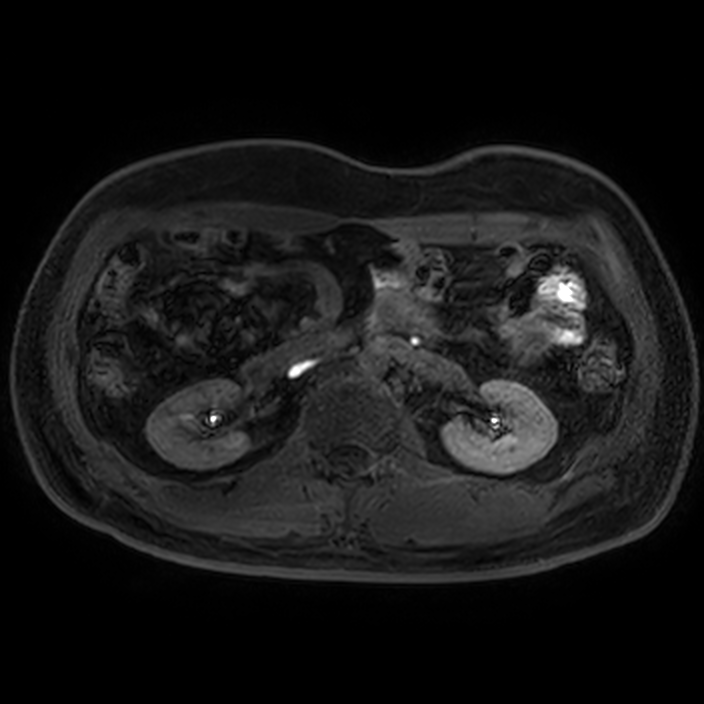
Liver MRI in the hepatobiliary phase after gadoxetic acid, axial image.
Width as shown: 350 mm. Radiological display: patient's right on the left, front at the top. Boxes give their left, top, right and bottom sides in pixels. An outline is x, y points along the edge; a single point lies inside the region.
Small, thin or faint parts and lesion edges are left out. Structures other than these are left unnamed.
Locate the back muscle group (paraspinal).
The right back muscle group (paraspinal) occupies outline (296, 478) (325, 480) (343, 490) (343, 519) (329, 535) (300, 535) (293, 529) (285, 537) (232, 533) (176, 517) (158, 503) (158, 492) (166, 484) (185, 486) (188, 490) (219, 488) (229, 494) (236, 484) (246, 480) (285, 482). The left back muscle group (paraspinal) lies at outline (398, 478) (424, 490) (463, 482) (476, 498) (521, 488) (533, 498) (533, 509) (515, 531) (483, 541) (416, 545) (408, 539) (388, 545) (367, 521) (356, 521) (356, 502) (366, 484).